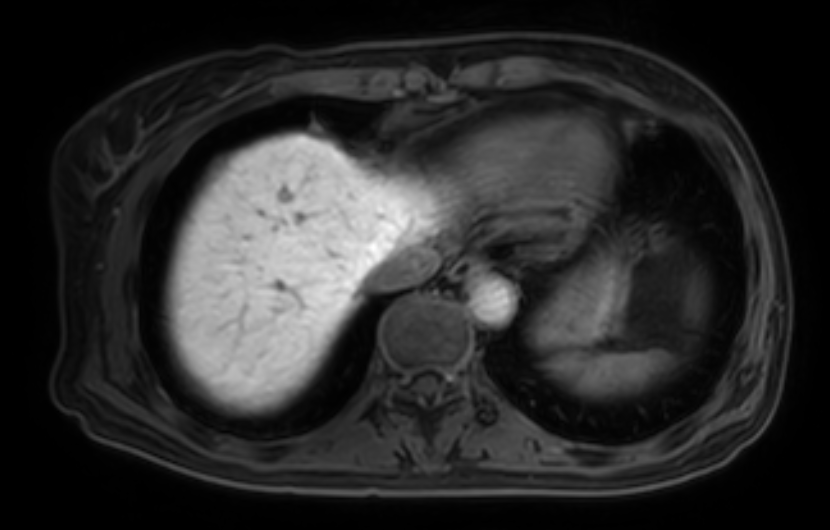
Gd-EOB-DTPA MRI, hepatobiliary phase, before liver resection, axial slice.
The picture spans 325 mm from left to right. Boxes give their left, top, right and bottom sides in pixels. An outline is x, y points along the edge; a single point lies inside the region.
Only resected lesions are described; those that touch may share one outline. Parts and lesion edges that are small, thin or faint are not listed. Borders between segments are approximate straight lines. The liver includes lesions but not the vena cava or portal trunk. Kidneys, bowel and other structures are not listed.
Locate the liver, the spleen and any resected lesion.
The liver occupies outline (295, 134) (328, 142) (366, 171) (413, 186) (430, 200) (431, 220) (400, 240) (359, 281) (306, 379) (274, 404) (245, 409) (215, 397) (179, 352) (170, 305) (176, 251) (199, 197) (233, 157) (265, 140). The spleen occupies outline (655, 349) (662, 350) (674, 359) (673, 369) (651, 385) (611, 393) (580, 392) (564, 379) (550, 374) (543, 366) (546, 359) (559, 353) (584, 353) (591, 358) (598, 358) (609, 354) (648, 353). Liver lesion: outline (281, 188) (285, 188) (291, 193) (292, 199) (290, 201) (283, 202) (278, 198) (277, 192), in segment VIII, measuring 7 mm on this slice, darker than the surrounding parenchyma.